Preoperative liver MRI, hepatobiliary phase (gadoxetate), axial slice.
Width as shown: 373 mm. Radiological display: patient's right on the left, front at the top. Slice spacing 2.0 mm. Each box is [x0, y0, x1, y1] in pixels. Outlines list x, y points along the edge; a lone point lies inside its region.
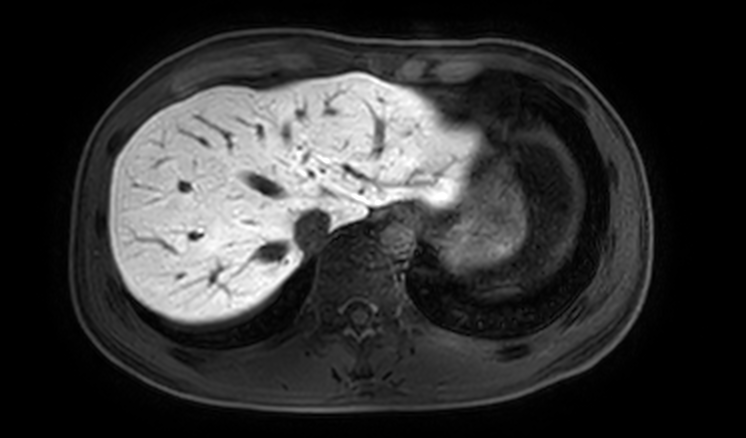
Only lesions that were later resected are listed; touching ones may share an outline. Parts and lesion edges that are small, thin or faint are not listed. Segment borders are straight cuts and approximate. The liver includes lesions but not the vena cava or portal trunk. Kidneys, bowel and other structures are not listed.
{"liver": "[112, 72, 483, 321]"}
No resected lesion lies on this slice.